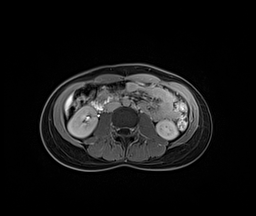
Liver MRI in the hepatobiliary phase after gadoxetic acid, transverse slice.
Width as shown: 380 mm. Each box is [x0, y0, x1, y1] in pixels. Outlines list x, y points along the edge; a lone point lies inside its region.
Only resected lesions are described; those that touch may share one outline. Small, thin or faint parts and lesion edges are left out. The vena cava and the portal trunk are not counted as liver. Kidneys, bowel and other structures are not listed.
Right paraspinal musculature: outline 100,141 103,141 105,143 108,141 111,147 112,147 113,145 119,145 122,151 122,157 116,160 108,160 101,156 98,158 91,156 87,150 88,146. The left paraspinal musculature lies at outline 149,141 165,146 164,152 157,158 155,155 142,160 130,160 128,158 130,148 134,144 139,143 140,145 142,145 144,142 148,144.
No resected lesion lies on this slice.